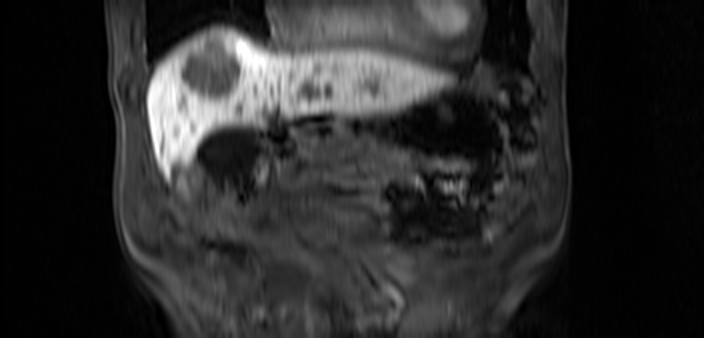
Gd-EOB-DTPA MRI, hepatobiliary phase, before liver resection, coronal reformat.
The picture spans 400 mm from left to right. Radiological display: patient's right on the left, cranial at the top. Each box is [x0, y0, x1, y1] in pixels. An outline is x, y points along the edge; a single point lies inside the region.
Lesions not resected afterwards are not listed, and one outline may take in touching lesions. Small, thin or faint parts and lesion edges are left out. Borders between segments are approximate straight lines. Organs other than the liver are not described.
S2 lies at (331, 71). S3 lies at (294, 105). S4: (248, 84). S5 is seen at (175, 134). S8 is seen at (182, 82). The hepatic lesion occupies [180, 37, 241, 99], in S4 and S8, measuring 37 mm on this slice, darker than the surrounding parenchyma.